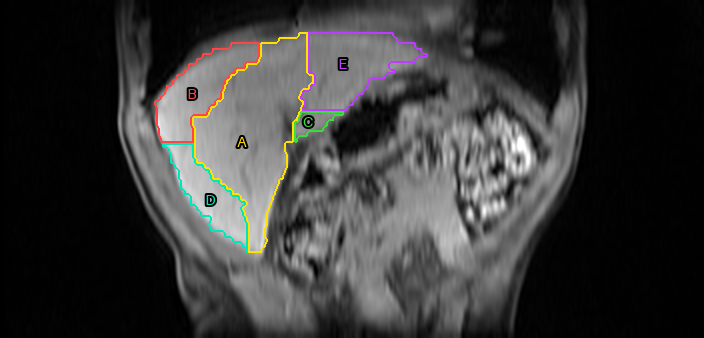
Liver MRI in the hepatobiliary phase after gadoxetic acid, coronal reconstruction from the axial series, with lettered outlines.
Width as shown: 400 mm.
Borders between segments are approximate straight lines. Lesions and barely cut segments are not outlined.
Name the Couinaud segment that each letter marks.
A: segment IV
B: segment VIII
C: segment III
D: segment V
E: segment II